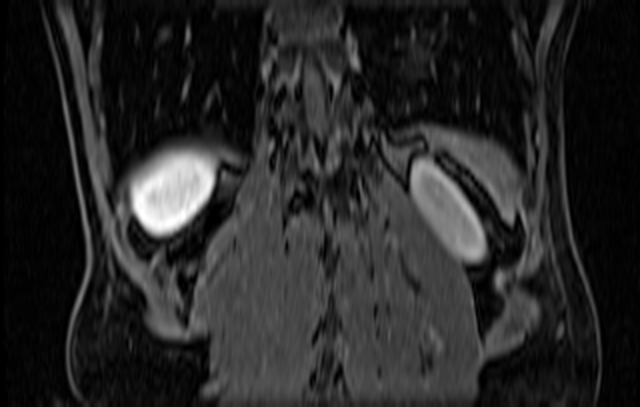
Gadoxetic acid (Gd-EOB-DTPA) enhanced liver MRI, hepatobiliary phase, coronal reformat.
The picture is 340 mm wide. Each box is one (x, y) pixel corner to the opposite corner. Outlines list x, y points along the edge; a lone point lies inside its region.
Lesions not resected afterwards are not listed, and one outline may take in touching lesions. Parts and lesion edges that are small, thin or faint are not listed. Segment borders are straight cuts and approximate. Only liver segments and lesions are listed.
Segment 6 occupies outline 157,164 208,164 213,176 207,196 195,213 189,214 172,231 149,231 134,207 134,187. Segment 7 lies at outline 173,153 196,153 199,158 205,159 205,163 164,163 164,159 170,158.
No resected lesion lies on this slice.